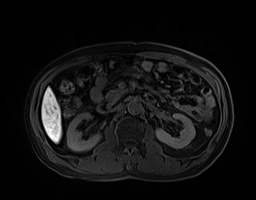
Liver MRI in the hepatobiliary phase after gadoxetic acid, axial image.
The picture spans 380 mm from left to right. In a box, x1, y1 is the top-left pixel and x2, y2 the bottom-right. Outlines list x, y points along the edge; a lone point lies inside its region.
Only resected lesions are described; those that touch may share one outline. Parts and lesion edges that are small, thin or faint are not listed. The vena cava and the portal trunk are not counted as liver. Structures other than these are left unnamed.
{"liver": "x1=42 y1=88 x2=61 y2=141", "right paraspinal muscle group (erector spinae)": "x1=79 y1=151 x2=127 y2=173", "left paraspinal muscle group (erector spinae)": "x1=134 y1=150 x2=179 y2=173"}